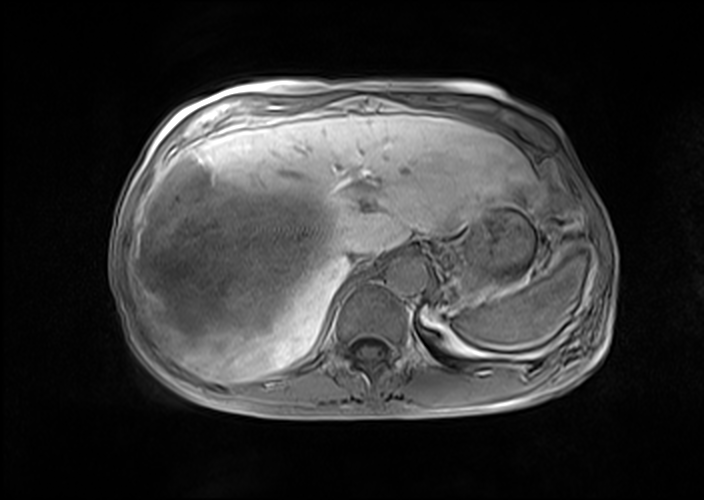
Preoperative liver MRI, hepatobiliary phase (gadoxetate), transverse slice.
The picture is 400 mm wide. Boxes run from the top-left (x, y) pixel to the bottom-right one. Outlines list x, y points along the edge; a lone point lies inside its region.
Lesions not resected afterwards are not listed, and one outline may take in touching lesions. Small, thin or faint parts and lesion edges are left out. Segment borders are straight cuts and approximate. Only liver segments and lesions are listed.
Couinaud segment I: outline 370,208 379,208 388,216 401,222 411,234 409,239 391,251 382,251 381,253 356,253 350,251 348,249 348,234 356,218. Couinaud segment II: outline 382,114 423,114 493,132 519,150 533,174 531,189 519,195 484,201 469,221 451,235 410,233 401,221 386,213. Couinaud segment IV: outline 344,114 381,114 383,146 385,211 372,203 355,218 351,227 236,129. Couinaud segment VII lies at outline 334,258 347,258 351,267 331,296 321,331 311,349 283,369 259,377 218,381 192,373 154,339 136,305 136,300 144,298. Couinaud segment VIII lies at outline 230,130 237,130 265,152 351,228 347,234 345,257 300,263 134,301 130,291 130,244 136,212 146,194 180,152. Liver lesion: outline 184,150 199,152 216,182 299,182 333,212 321,259 311,268 289,319 267,341 227,357 182,355 174,349 150,321 138,285 136,260 146,208 156,184, located in Couinaud segment VIII with extension into Couinaud segment VII, longest diameter 121 mm here, hypointense to the surrounding liver.